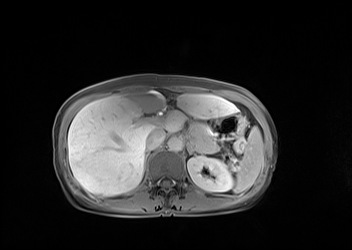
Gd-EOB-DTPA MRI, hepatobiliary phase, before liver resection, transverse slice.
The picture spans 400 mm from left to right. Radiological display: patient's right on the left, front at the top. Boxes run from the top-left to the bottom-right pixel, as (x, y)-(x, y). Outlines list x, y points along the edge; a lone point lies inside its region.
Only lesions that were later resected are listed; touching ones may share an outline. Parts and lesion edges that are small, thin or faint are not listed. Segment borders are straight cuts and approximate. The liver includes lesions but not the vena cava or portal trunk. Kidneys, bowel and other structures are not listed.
Located structures:
- Liver: outline (122, 93) (127, 93) (128, 96) (137, 104) (138, 110) (142, 114) (142, 116) (155, 125) (155, 127) (149, 131) (145, 138) (142, 176) (136, 186) (130, 191) (121, 192) (114, 195) (95, 194) (85, 189) (73, 175) (68, 160) (68, 132) (74, 117) (86, 104) and point (174, 121) and outline (182, 94) (212, 94) (233, 104) (239, 110) (239, 112) (224, 116) (210, 117) (208, 119) (194, 118) (192, 115) (186, 113) (177, 106) (177, 97)
- Spleen: outline (254, 127) (257, 129) (260, 138) (260, 167) (254, 180) (253, 180) (244, 190) (236, 191) (235, 189) (237, 185) (237, 174) (239, 173) (248, 148) (249, 135) (252, 132) (252, 129)
- Right paraspinal muscle group (erector spinae): outline (136, 194) (146, 194) (147, 198) (150, 200) (161, 197) (161, 205) (159, 207) (157, 205) (152, 211) (146, 211) (144, 207) (141, 208) (141, 211) (117, 210) (107, 206) (103, 202) (104, 200) (130, 198)
- Left paraspinal muscle group (erector spinae): outline (189, 192) (194, 192) (202, 197) (223, 198) (228, 201) (224, 205) (212, 209) (181, 210) (179, 208) (176, 209) (173, 205) (170, 206) (168, 204) (167, 201) (170, 197) (177, 196) (179, 200) (183, 200) (184, 195)
No resected lesion lies on this slice.